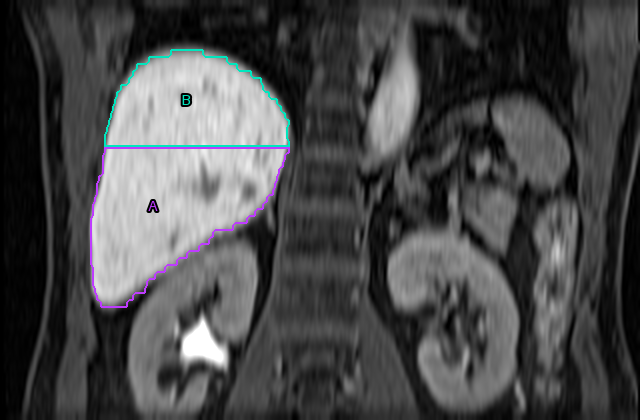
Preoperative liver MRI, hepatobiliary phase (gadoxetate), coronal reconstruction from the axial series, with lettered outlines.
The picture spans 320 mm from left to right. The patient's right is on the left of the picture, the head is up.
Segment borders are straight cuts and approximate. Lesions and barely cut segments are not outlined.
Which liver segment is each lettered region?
A: S6
B: S7